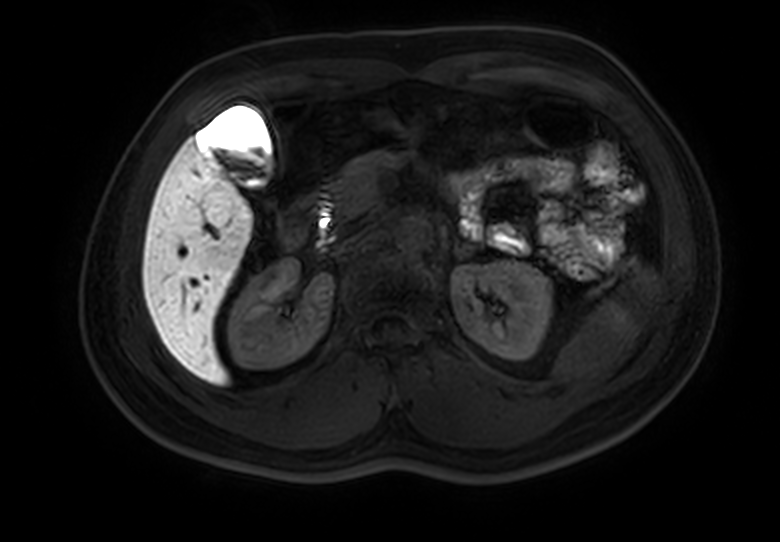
Hepatobiliary-phase MRI of the liver with Gd-EOB-DTPA, axial slice.
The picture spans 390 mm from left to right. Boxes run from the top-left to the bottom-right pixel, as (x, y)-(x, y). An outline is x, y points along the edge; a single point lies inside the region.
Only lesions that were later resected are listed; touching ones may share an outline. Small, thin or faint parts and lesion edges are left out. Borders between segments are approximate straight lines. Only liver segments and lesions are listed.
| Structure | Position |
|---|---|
| segment 5 | (142, 138)-(249, 293) |
| segment 6 | (144, 278)-(237, 387) |
No resected lesion lies on this slice.